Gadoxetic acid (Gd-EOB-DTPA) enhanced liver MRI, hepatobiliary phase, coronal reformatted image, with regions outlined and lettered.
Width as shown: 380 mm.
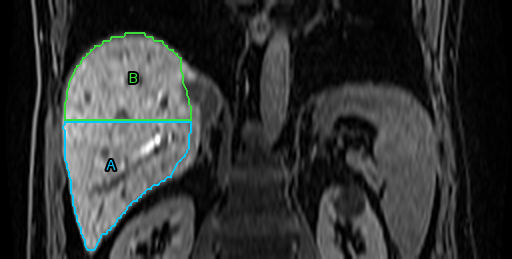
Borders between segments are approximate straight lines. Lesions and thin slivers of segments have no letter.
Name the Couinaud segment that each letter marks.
A: segment V (right anterior section, inferior)
B: segment VIII (right anterior section, superior)